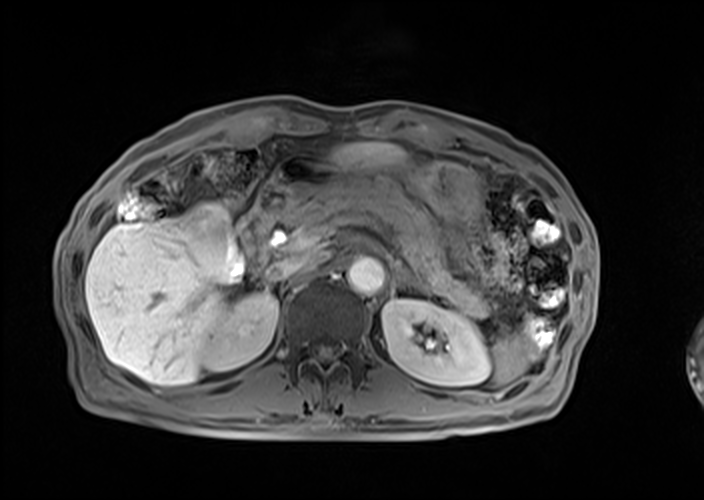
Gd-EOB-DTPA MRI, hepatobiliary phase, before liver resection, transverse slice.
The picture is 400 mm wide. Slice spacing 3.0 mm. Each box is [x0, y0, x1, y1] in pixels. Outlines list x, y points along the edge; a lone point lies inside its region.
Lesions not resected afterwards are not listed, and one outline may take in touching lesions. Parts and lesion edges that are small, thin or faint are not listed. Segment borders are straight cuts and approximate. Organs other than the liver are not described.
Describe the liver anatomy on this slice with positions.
Segment III lies at (373, 154). Segment V lies at (141, 259). Segment VI is seen at (156, 337).